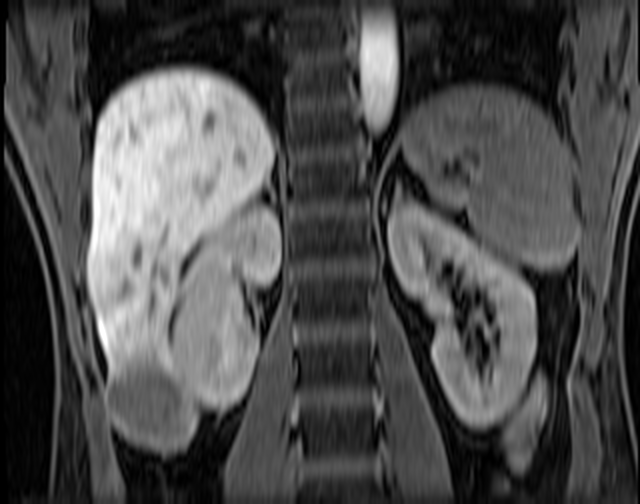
Hepatobiliary-phase MRI of the liver with Gd-EOB-DTPA, coronal reconstruction from the axial series.
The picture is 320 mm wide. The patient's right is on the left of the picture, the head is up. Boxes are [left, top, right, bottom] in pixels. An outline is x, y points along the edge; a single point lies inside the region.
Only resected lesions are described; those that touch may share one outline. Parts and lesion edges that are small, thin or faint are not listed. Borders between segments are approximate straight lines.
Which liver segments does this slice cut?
Couinaud segments VI and VII.
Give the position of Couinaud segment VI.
[88, 189, 253, 447].
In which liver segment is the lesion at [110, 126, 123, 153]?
Couinaud segment VII.
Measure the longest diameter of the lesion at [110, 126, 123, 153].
About 15 mm.
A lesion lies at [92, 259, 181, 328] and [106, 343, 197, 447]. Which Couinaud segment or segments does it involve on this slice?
Couinaud segment VI.
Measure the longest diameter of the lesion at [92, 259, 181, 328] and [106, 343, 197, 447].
About 58 mm (largest piece).
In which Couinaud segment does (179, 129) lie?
Couinaud segment VII.